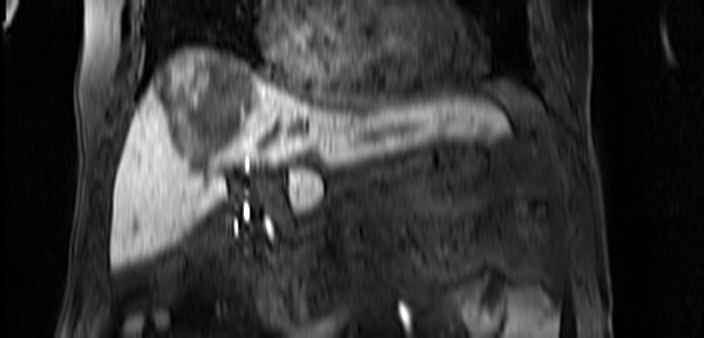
Hepatobiliary-phase MRI of the liver with Gd-EOB-DTPA, coronal reformatted image.
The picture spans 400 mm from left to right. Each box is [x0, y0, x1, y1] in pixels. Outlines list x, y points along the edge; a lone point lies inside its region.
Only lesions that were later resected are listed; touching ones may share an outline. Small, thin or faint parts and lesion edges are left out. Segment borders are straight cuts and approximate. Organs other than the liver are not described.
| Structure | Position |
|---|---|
| segment I | (306, 191) |
| segment II | (339, 139) |
| segment IV | (289, 122) |
| segment V | (149, 215) |
| segment VIII | (203, 115) |
| liver lesion | [152, 48, 257, 163]; lying in segment VIII; 68 mm across on this slice; hypointense relative to the liver |